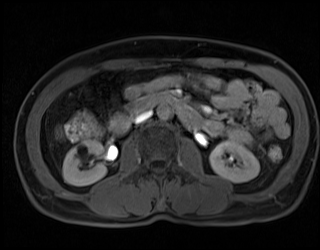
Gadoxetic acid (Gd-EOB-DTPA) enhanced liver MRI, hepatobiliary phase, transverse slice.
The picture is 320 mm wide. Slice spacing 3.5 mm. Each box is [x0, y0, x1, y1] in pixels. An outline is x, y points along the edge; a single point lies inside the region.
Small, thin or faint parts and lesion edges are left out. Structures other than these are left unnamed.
The right paraspinal muscle group is seen at [92, 181, 158, 217]. The left paraspinal muscle group occupies [164, 179, 228, 214].